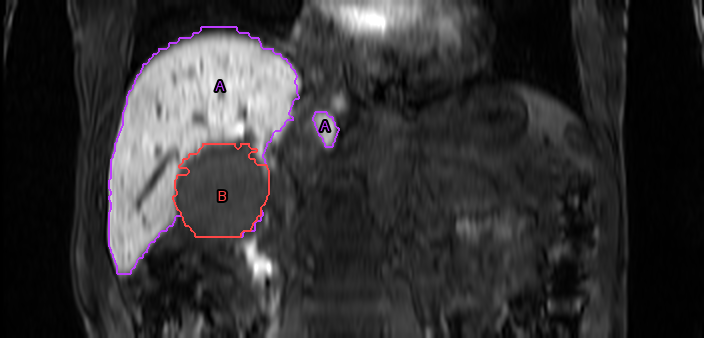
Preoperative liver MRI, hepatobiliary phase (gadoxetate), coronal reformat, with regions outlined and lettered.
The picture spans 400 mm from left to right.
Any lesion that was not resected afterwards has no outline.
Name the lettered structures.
A: liver
B: focal liver lesion (later resected)